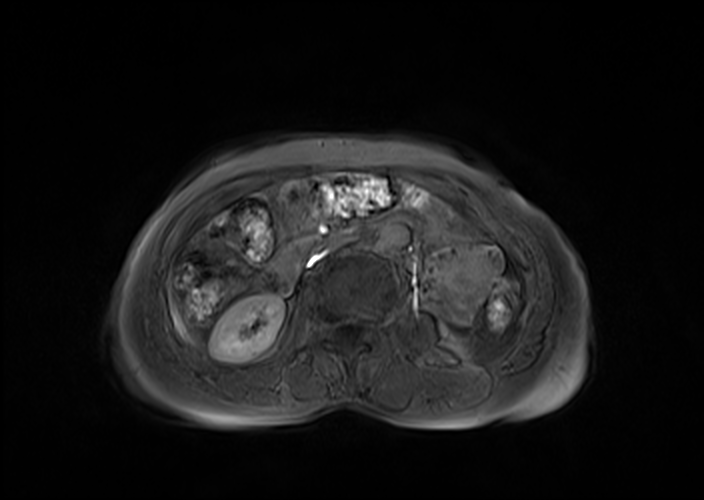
Preoperative liver MRI, hepatobiliary phase (gadoxetate), axial image.
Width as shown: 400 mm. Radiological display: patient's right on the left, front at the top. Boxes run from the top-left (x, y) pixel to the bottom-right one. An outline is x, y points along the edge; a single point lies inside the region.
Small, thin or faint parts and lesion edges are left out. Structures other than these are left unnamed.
The right paraspinal musculature is seen at (251, 388). Left paraspinal musculature: outline 370,354 401,356 406,364 423,358 438,366 477,368 489,376 489,383 483,397 469,409 430,411 417,397 396,407 360,391 360,366.